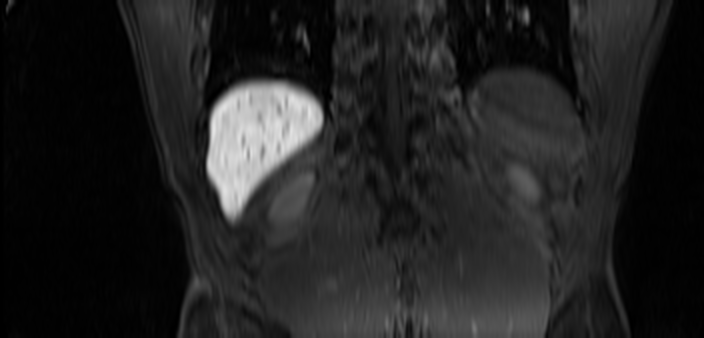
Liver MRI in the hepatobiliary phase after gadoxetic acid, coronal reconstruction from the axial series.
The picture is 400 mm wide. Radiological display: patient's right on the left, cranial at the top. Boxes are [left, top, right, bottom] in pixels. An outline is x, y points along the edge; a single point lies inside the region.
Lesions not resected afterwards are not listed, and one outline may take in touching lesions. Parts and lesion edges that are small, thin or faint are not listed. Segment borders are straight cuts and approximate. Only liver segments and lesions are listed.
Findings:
- Segment VI: outline 212,127 317,127 317,130 302,147 297,147 276,168 265,173 253,186 241,209 229,216 218,186 208,172
- Segment VII: outline 257,79 266,79 269,85 293,85 295,90 304,90 317,101 321,125 211,126 212,112 218,101 236,85 254,85